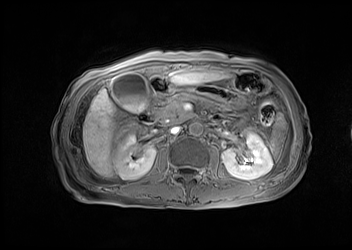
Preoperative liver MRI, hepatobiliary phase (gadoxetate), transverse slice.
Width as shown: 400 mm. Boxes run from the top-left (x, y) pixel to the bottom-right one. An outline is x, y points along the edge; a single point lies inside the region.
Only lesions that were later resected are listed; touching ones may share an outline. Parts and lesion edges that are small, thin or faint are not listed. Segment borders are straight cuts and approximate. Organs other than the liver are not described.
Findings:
- Segment III: outline 191,71 217,71 225,73 228,76 218,80 193,84 176,84 171,79 171,76 176,73
- Segment V: outline 103,89 105,89 107,95 117,109 117,130 115,139 113,145 85,150 83,142 84,120 92,100
- Segment VI: outline 109,146 113,146 112,147 113,175 110,177 102,175 97,172 89,163 85,152 85,151 104,148